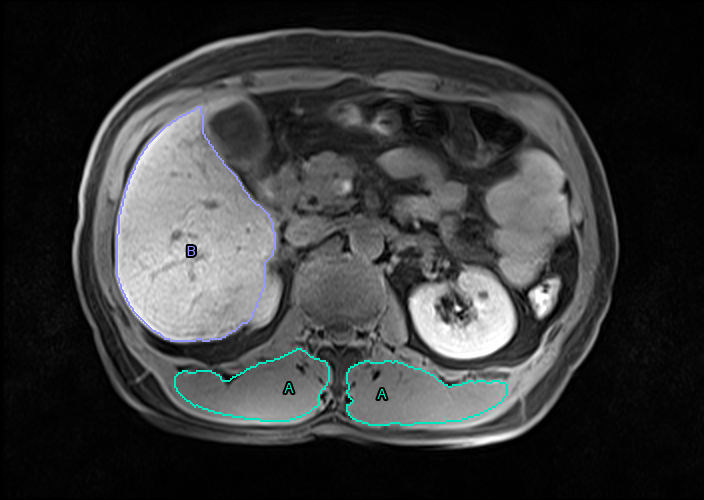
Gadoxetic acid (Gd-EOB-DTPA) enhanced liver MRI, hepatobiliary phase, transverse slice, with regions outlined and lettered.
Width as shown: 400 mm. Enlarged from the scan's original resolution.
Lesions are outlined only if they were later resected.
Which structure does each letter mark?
A: paraspinal muscle group
B: liver